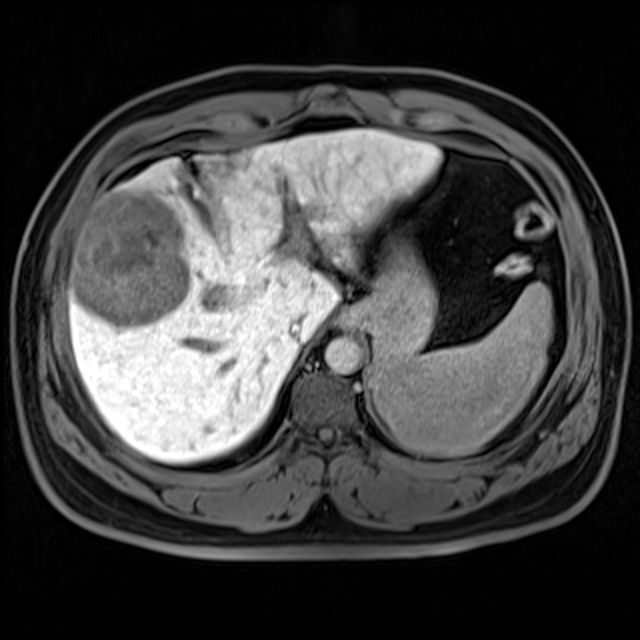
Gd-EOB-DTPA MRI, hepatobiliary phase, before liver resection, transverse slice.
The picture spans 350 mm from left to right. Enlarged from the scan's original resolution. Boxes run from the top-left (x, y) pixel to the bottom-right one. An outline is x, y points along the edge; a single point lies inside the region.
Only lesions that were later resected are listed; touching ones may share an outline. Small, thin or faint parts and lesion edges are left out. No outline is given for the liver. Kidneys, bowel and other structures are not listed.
{"spleen": "outline 530,286 543,286 547,292 551,325 543,365 521,405 483,441 467,449 430,451 396,435 374,405 374,378 410,360 485,342 510,317", "focal liver lesion": "outline 128,188 157,190 181,216 187,228 181,257 189,262 193,279 191,293 173,313 147,327 116,333 107,323 76,305 70,291 70,266 78,238 94,206 106,194; longest diameter 82 mm here"}